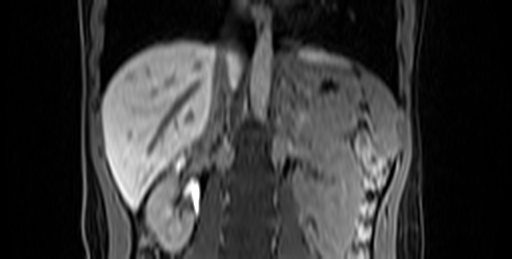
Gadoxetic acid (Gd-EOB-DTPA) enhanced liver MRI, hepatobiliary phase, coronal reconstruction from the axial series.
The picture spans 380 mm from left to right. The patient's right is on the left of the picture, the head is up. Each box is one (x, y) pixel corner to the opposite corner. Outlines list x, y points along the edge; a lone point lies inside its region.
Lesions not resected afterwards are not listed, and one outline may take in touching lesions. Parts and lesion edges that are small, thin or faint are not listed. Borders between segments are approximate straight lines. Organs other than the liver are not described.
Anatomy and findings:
- Segment I (caudate lobe): outline 230,53 237,53 241,61 239,79 234,88 230,87 228,79 228,57
- Segment II (left lateral section, superior): outline 298,49 323,49 325,53 335,53 337,57 345,57 345,59 347,61 351,61 351,63 350,64 305,64 302,59 302,53 299,52
- Segment V (right anterior section, inferior): outline 104,105 122,105 124,109 136,109 137,112 111,112 109,116 106,116
- Segment VI (right posterior section, inferior): outline 125,105 209,105 201,132 192,141 182,145 151,179 135,209 128,205 112,172 104,136 104,113 109,117 111,113 138,112 136,108 124,108
- Segment VII (right posterior section, superior): outline 171,40 194,40 197,45 213,49 213,83 209,104 128,104 124,96 115,96 112,92 106,96 110,82 132,57 136,57 144,49 152,49 154,45 168,45
- Segment VIII (right anterior section, superior): outline 111,93 115,97 124,97 127,104 104,104 104,98